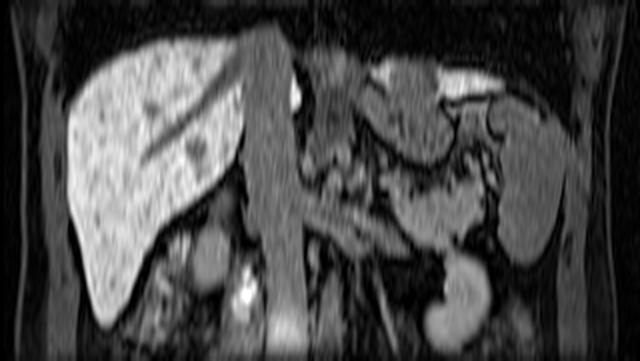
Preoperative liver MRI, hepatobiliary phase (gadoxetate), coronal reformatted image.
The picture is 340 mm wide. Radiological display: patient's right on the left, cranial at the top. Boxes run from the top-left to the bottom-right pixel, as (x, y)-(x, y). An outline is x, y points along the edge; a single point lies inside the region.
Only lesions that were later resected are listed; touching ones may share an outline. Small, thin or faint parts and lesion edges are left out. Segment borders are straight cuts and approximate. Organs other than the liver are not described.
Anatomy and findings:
- Segment 2: (410, 86)
- Segment 6: (122, 184)
- Segment 7: (191, 83)
- Focal liver lesion: (378, 62)-(439, 112); lying in segment 2; longest diameter 39 mm here; hypointense to the surrounding liver